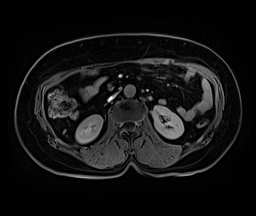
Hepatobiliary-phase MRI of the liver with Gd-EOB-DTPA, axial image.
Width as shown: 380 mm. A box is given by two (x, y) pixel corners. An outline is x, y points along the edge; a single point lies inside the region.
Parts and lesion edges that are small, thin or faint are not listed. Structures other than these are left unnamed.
Right paraspinal musculature: (81, 137)-(127, 167). The left paraspinal musculature is seen at (133, 137)-(180, 166).